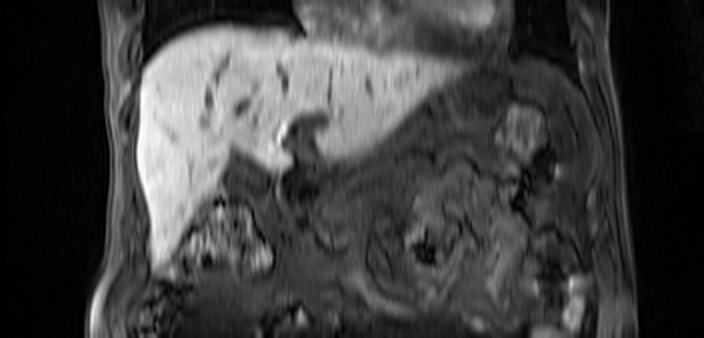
Liver MRI in the hepatobiliary phase after gadoxetic acid, coronal reformat.
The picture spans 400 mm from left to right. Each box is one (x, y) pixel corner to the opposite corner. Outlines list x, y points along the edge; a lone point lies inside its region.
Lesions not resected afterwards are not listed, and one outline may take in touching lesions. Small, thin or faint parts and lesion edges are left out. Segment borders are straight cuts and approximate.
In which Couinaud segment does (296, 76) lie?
Segment 4.
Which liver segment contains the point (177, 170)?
Segment 5.
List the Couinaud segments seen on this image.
Segments 2, 3, 4, 5 and 8.
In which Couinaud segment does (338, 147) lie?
Segment 3.
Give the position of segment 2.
Outline 330,48 347,48 349,53 416,53 435,63 452,63 463,72 431,89 392,131 322,131 326,120 322,112 328,109 326,96 336,93 338,85 332,80 342,77.
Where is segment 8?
Outline 195,26 210,26 219,46 231,58 263,59 261,67 253,70 249,80 251,98 243,120 251,130 138,131 140,85 148,59 171,37 192,32.